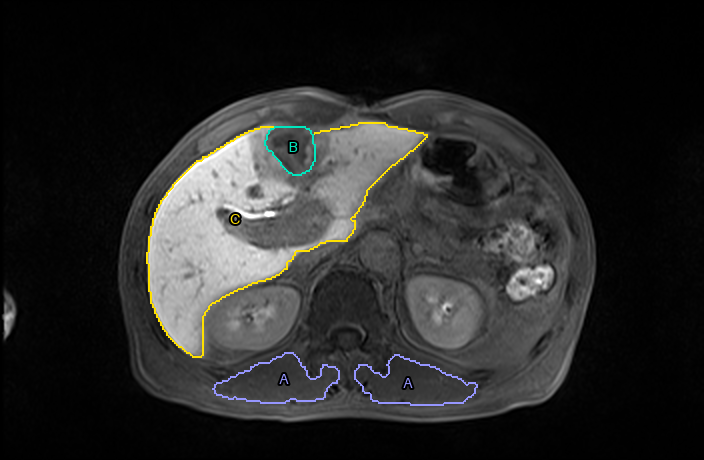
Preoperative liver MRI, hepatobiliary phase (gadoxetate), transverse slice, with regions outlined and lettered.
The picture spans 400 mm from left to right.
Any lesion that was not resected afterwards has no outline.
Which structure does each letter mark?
A: paraspinal muscle group
B: hepatic lesion (later resected)
C: liver